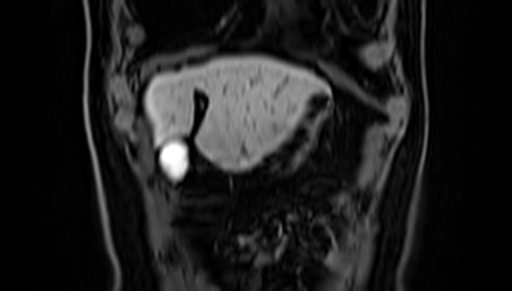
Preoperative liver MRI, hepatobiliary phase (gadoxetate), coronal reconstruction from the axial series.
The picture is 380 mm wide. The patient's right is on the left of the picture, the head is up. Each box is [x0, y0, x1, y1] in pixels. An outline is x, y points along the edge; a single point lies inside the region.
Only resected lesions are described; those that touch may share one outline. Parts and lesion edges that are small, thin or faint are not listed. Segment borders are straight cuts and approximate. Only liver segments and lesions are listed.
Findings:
- Couinaud segment II: outline 234,57 271,57 273,61 283,61 285,65 307,69 323,84 210,84 216,77 222,77 228,69 236,67
- Couinaud segment III: outline 205,85 323,87 307,98 305,111 295,128 276,149 264,153 261,160 250,165 248,169 225,169 223,165 207,157 196,140 210,103 210,98 204,91
- Couinaud segment IV: outline 220,57 233,57 235,67 228,68 203,88 193,90 193,124 189,132 161,136 158,140 146,107 146,94 154,77 160,73 178,73 180,69 198,69
No lesion that was later resected is cut by this slice.